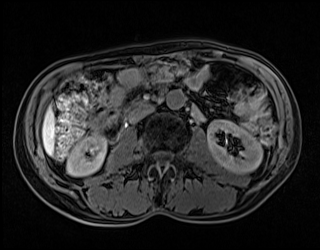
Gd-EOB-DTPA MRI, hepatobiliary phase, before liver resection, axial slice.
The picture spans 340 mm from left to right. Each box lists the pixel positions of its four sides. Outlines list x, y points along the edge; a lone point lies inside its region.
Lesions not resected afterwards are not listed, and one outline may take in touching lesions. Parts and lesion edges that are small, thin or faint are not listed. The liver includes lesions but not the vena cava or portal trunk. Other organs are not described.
The liver occupies left=43, top=106, right=53, bottom=155. The right paraspinal muscle group occupies left=88, top=178, right=156, bottom=214. Left paraspinal muscle group: left=166, top=179, right=236, bottom=212.